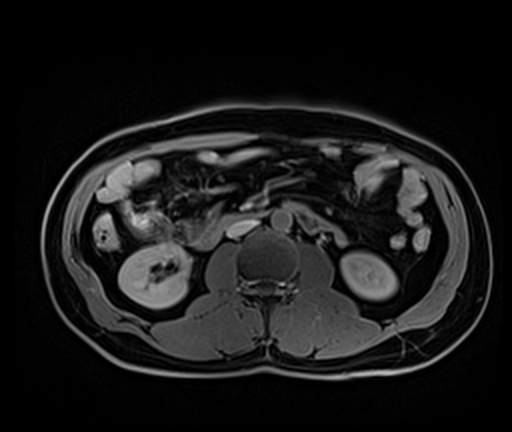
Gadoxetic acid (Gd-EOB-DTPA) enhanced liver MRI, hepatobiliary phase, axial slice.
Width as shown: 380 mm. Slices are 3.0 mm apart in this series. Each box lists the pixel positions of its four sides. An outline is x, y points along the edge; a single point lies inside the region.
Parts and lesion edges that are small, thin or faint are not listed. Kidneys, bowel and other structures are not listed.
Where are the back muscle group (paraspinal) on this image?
The right back muscle group (paraspinal) occupies left=152, top=298, right=263, bottom=359. The left back muscle group (paraspinal) lies at left=270, top=296, right=379, bottom=359.